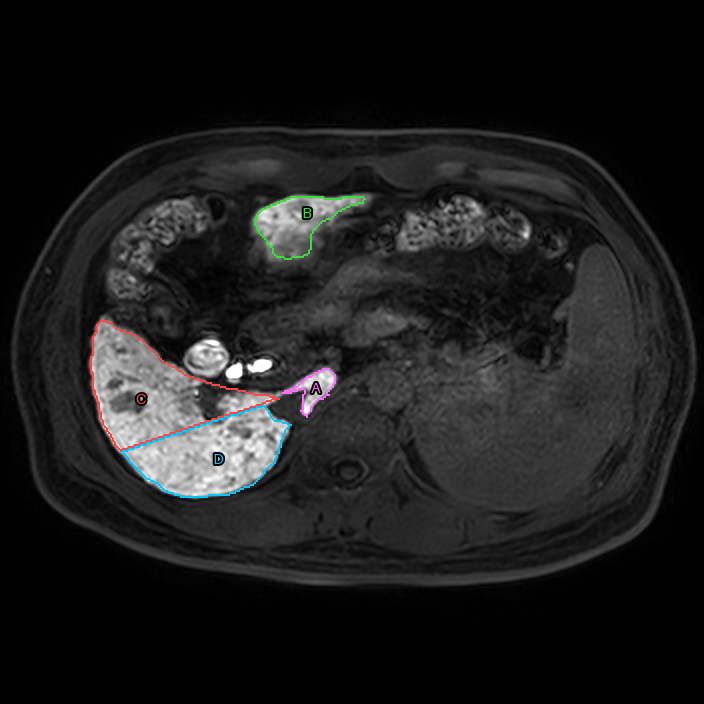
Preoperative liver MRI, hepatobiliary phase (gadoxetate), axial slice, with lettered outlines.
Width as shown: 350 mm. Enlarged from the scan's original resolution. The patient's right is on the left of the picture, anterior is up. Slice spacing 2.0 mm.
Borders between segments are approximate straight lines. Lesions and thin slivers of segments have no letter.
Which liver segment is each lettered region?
A: Couinaud segment I
B: Couinaud segment III
C: Couinaud segment V
D: Couinaud segment VI